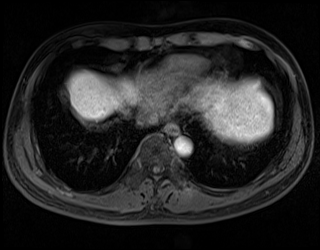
Liver MRI in the hepatobiliary phase after gadoxetic acid, axial image.
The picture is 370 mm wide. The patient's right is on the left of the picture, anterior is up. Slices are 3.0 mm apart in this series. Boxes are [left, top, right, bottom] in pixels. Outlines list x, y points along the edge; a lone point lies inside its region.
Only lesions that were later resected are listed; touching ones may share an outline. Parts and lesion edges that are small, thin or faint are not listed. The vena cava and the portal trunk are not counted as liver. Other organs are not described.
The liver lies at [67, 71, 138, 119] and [195, 80, 272, 142].
No resected lesion lies on this slice.